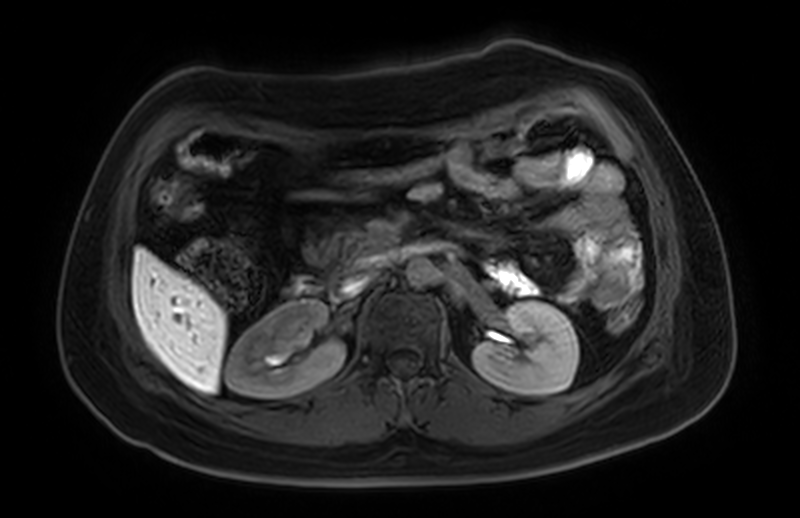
Hepatobiliary-phase MRI of the liver with Gd-EOB-DTPA, axial slice.
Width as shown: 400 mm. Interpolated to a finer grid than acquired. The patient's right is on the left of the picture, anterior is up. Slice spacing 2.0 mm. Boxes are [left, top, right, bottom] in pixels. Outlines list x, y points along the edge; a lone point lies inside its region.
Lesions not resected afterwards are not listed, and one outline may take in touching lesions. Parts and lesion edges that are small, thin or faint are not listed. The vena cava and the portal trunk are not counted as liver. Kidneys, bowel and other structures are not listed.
The liver occupies outline 140,248 205,292 221,312 225,337 213,391 198,389 180,379 146,341 132,297 134,254. Right paraspinal muscle group: outline 382,380 391,384 397,396 397,409 383,420 383,431 369,439 318,443 272,433 242,419 246,414 268,410 307,414 318,400 342,392 357,392 359,399 371,406 378,399. The left paraspinal muscle group lies at outline 452,384 516,412 563,404 563,413 551,425 513,439 432,437 426,431 427,421 416,423 410,400 420,388 431,386 439,406.